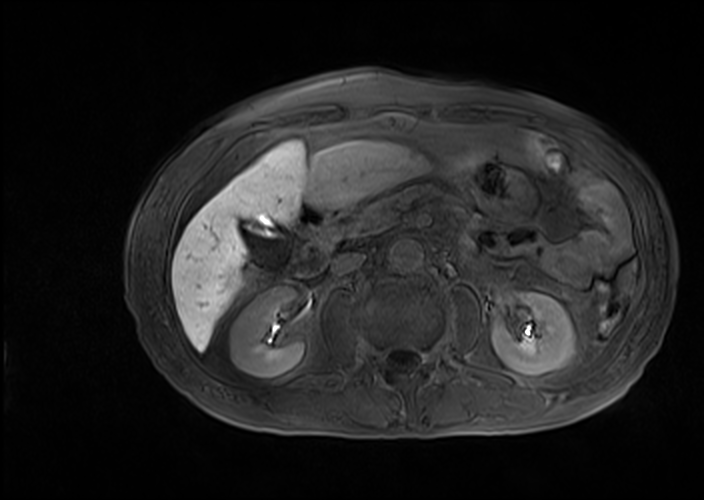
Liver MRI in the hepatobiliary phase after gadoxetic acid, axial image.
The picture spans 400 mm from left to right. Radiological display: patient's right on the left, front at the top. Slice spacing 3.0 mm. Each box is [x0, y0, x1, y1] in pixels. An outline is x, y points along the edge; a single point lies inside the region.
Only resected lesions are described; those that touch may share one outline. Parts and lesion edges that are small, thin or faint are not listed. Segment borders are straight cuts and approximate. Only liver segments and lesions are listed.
{"segment III": "(350, 170)", "segment IV": "(280, 181)", "segment V": "(213, 239)", "segment VI": "(199, 294)"}
This slice passes through no resected lesion.